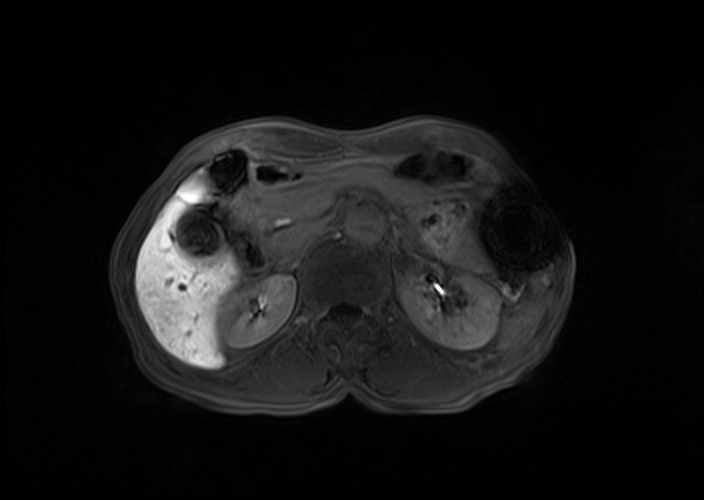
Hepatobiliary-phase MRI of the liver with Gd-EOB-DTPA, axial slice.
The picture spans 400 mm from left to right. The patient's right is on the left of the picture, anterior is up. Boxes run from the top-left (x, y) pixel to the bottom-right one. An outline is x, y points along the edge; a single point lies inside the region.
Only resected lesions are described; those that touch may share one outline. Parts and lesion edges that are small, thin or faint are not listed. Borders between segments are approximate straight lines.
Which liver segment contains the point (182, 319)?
Segment VI (right posterior section, inferior).
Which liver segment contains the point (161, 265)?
Segment V (right anterior section, inferior).
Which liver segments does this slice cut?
Segments V and VI.